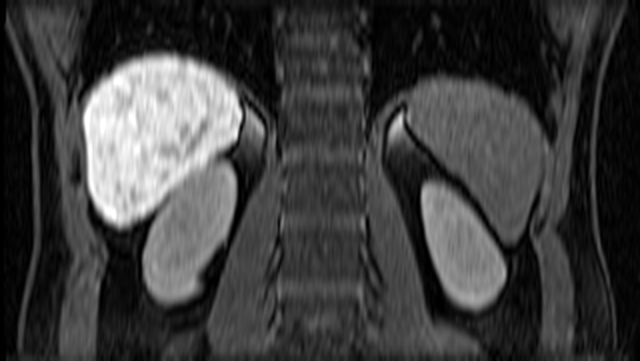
Gd-EOB-DTPA MRI, hepatobiliary phase, before liver resection, coronal reformat.
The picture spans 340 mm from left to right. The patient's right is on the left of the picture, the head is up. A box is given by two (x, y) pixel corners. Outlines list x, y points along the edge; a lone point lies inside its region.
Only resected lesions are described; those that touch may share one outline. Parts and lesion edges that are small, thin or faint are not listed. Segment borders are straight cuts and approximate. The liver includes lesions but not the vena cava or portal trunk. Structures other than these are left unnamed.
The liver is seen at outline (135, 56) (190, 56) (203, 68) (212, 68) (233, 91) (239, 108) (237, 133) (228, 146) (215, 151) (200, 168) (193, 168) (185, 179) (179, 179) (170, 191) (165, 191) (161, 201) (140, 219) (131, 219) (128, 225) (113, 225) (96, 207) (88, 184) (84, 119) (92, 91). Spleen: outline (439, 79) (472, 79) (475, 85) (525, 102) (529, 117) (535, 119) (539, 150) (533, 195) (527, 218) (519, 221) (519, 229) (508, 242) (472, 187) (414, 133) (410, 97).
No lesion that was later resected is cut by this slice.